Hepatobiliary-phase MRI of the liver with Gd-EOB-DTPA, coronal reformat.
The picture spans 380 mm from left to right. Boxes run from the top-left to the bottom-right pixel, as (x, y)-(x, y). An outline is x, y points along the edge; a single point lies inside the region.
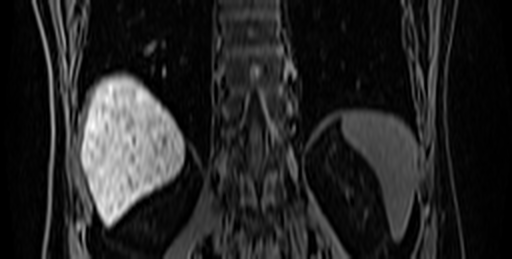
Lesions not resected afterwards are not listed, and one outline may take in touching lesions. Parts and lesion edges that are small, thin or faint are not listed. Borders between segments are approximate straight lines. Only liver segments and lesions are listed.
Anatomy and findings:
- Segment 6: (82, 121)-(183, 226)
- Segment 7: (88, 77)-(171, 120)